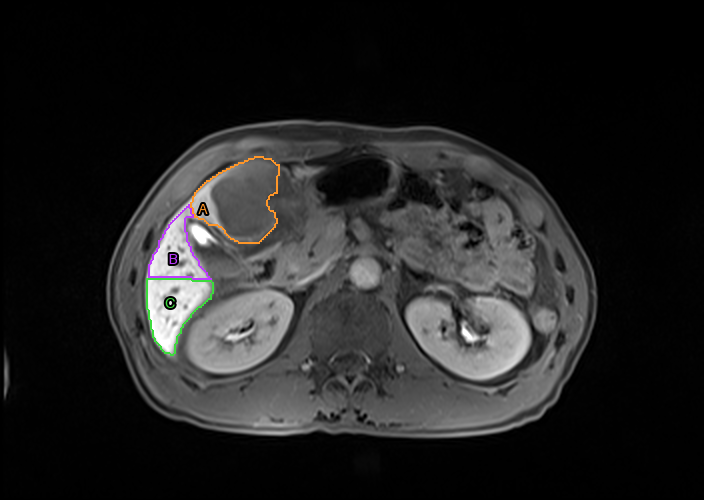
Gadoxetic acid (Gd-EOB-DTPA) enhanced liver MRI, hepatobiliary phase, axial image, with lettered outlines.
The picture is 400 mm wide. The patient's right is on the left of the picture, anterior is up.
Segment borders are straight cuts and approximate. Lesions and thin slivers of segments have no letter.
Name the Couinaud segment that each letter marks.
A: S4
B: S5
C: S6